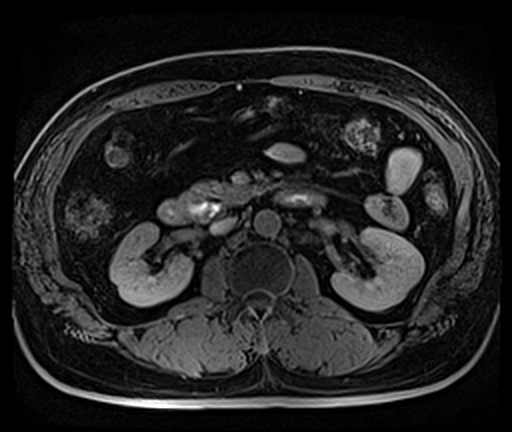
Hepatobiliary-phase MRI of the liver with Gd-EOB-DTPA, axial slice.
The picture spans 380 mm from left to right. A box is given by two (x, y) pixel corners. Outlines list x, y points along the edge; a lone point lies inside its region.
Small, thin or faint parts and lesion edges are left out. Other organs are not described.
The right back muscle group (paraspinal) lies at (136, 318)-(251, 379). Left back muscle group (paraspinal): (264, 318)-(375, 375).